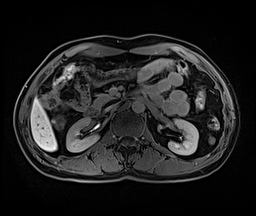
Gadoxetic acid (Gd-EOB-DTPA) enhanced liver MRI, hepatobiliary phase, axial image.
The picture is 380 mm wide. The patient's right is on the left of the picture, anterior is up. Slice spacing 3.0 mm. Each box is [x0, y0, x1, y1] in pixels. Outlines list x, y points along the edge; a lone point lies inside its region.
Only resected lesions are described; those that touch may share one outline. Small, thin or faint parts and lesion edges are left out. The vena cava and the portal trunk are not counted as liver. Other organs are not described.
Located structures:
- Liver: outline 35,99 38,101 44,111 50,125 56,142 56,148 54,150 46,150 42,148 34,139 31,126 31,112
- Right paraspinal musculature: outline 102,149 110,149 113,154 117,152 121,155 122,160 117,163 121,166 120,169 114,171 101,169 99,173 87,173 64,165 64,162 83,156 86,156 87,160 91,160 92,154
- Left paraspinal musculature: outline 143,149 155,151 163,160 171,158 191,165 189,168 166,173 149,172 134,168 129,157 132,153 141,154
No resected lesion lies on this slice.